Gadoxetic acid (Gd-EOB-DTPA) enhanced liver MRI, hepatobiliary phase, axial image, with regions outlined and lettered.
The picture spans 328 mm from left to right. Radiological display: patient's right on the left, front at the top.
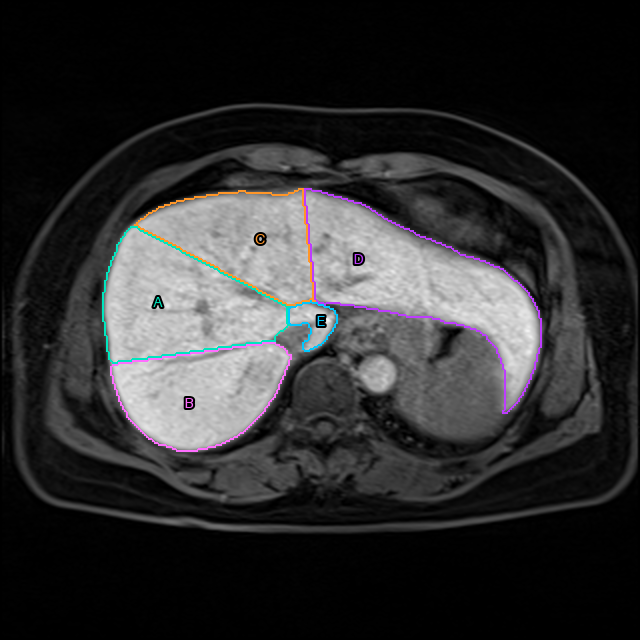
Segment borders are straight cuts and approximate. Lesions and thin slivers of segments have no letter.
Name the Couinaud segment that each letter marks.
A: segment VIII
B: segment VII
C: segment IV
D: segment II
E: segment I